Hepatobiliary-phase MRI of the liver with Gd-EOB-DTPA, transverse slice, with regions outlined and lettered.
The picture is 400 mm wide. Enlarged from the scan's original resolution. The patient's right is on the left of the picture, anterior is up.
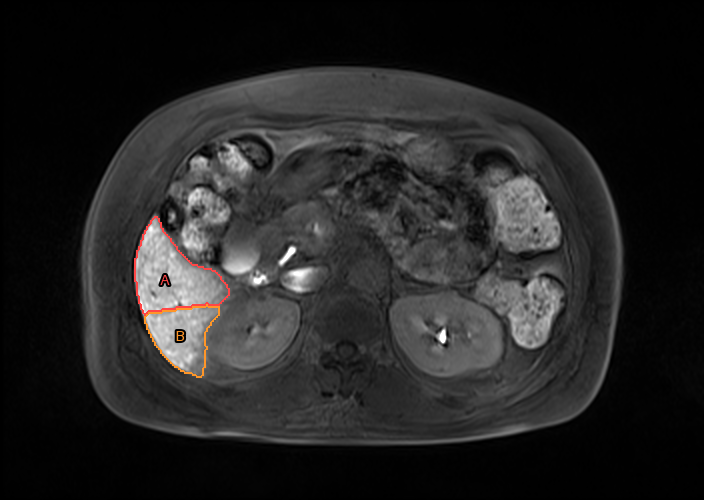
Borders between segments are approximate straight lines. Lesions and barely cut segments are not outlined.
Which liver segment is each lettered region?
A: segment V
B: segment VI